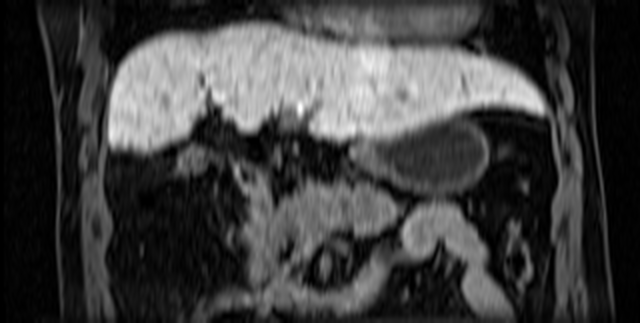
Gadoxetic acid (Gd-EOB-DTPA) enhanced liver MRI, hepatobiliary phase, coronal reformat.
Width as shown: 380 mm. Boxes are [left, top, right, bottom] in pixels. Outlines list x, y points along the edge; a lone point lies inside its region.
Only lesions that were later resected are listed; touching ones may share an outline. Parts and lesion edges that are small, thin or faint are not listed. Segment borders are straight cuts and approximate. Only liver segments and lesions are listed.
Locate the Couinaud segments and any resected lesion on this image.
Couinaud segment II is seen at outline 323,40 334,40 336,45 442,45 444,50 466,50 469,56 505,61 507,66 521,71 535,87 543,109 523,110 520,105 469,105 454,115 304,115 304,107 320,79. Couinaud segment III occupies outline 303,116 439,116 439,119 427,120 424,125 415,125 400,135 389,135 386,140 329,140 326,135 315,135 310,122 303,120. Couinaud segment IV: outline 243,20 268,20 283,30 296,30 310,40 321,41 319,79 303,110 275,110 254,130 241,130 236,120 220,110 230,59 228,26 240,25. Couinaud segment V occupies outline 109,126 188,126 189,129 176,140 165,140 157,150 130,150 128,145 112,145. Couinaud segment VIII: outline 226,26 229,59 219,110 216,105 209,105 190,126 110,125 112,87 122,61 131,50 137,50 143,40 153,40 155,35 162,35 165,30 224,30.
No lesion that was later resected is cut by this slice.